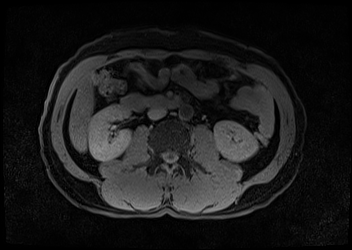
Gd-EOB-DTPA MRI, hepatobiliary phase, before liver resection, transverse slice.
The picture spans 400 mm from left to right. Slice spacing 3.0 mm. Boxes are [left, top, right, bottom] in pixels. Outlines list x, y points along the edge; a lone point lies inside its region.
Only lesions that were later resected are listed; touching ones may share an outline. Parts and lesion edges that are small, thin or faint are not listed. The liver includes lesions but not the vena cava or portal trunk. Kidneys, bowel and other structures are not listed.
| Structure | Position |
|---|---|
| liver | [69, 78, 93, 153] |
| right back muscle group (paraspinal) | [101, 167, 164, 207] |
| left back muscle group (paraspinal) | [172, 170, 237, 210] |
No lesion that was later resected is cut by this slice.